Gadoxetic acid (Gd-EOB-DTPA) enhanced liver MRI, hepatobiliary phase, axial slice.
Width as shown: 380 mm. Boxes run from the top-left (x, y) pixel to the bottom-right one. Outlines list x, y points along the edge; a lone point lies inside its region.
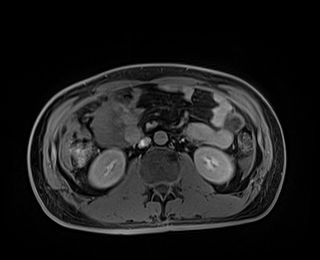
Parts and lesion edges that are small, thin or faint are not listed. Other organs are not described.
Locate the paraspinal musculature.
The right paraspinal musculature lies at outline 134,197 142,197 144,208 149,203 156,204 158,219 156,219 156,215 154,214 153,216 148,216 151,221 126,219 122,222 109,222 98,220 86,213 86,208 96,200 126,200. The left paraspinal musculature occupies outline 185,194 198,195 205,198 236,197 243,200 243,207 231,214 207,216 204,218 200,214 195,214 190,217 175,217 173,213 167,213 167,205 176,200 184,201.